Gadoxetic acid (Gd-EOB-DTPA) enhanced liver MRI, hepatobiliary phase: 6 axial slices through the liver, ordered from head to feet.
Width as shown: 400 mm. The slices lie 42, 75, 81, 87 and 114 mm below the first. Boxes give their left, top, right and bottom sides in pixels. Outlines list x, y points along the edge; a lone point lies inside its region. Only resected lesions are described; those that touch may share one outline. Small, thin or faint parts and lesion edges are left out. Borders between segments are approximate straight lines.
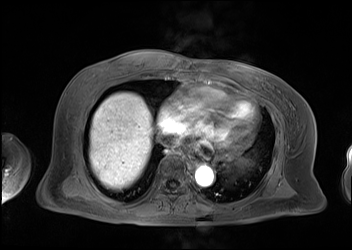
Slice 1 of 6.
Cuts segments 4, 7 and 8.
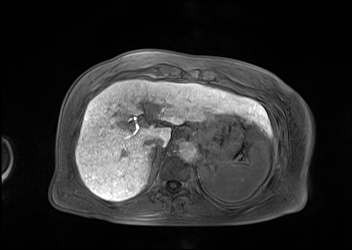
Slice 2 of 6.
Cuts segments 1, 2, 4, 7 and 8.
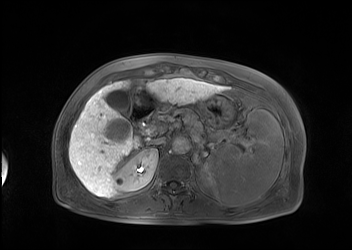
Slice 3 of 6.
Cuts segments 3, 4, 5 and 6. Liver lesion at left=104, top=118, right=131, bottom=141, in segment 5, 32 mm across on this slice, hypointense to the surrounding liver.
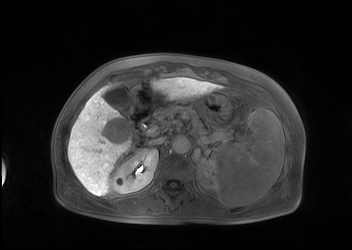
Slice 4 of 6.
Cuts segments 3, 5 and 6. Liver lesion at left=101, top=117, right=131, bottom=144, lying in segment 5, longest diameter 36 mm here, hypointense to the surrounding liver.
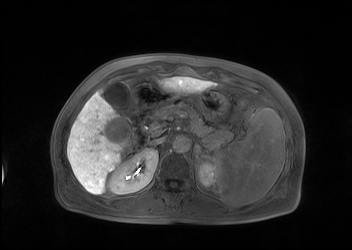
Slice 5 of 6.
Cuts segments 3, 5 and 6. Liver lesion at left=104, top=117, right=132, bottom=144, in segment 5, longest diameter 34 mm here, darker than the surrounding parenchyma.
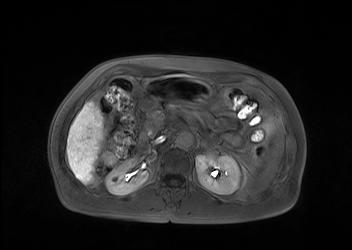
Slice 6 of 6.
Cuts segments 5 and 6.
Summary: liver lesion in segment 5, up to 36 mm across; later resected.